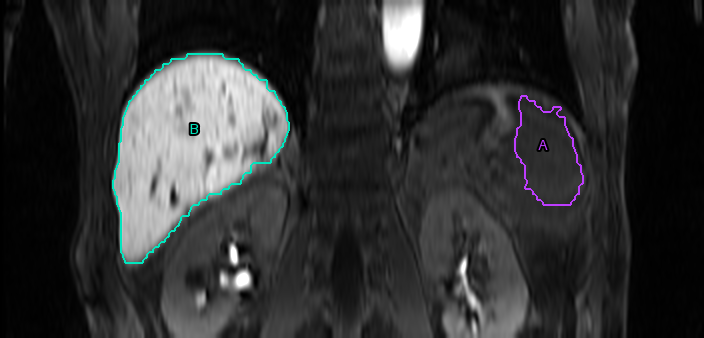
Liver MRI in the hepatobiliary phase after gadoxetic acid, coronal reformat, with lettered outlines.
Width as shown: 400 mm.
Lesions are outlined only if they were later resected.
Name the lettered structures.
A: spleen
B: liver